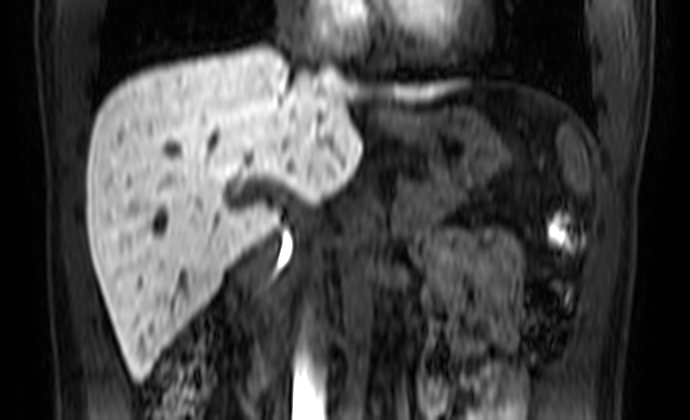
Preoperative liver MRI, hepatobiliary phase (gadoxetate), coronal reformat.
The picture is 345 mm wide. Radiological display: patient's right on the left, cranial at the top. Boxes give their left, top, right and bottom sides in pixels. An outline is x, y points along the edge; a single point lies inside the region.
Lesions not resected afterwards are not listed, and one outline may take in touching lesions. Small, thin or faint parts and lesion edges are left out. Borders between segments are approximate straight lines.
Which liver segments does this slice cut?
Segments I, II, IV, V and VIII.
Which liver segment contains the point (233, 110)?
Segment VIII.
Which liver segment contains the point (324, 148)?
Segment I.
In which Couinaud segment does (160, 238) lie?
Segment V.